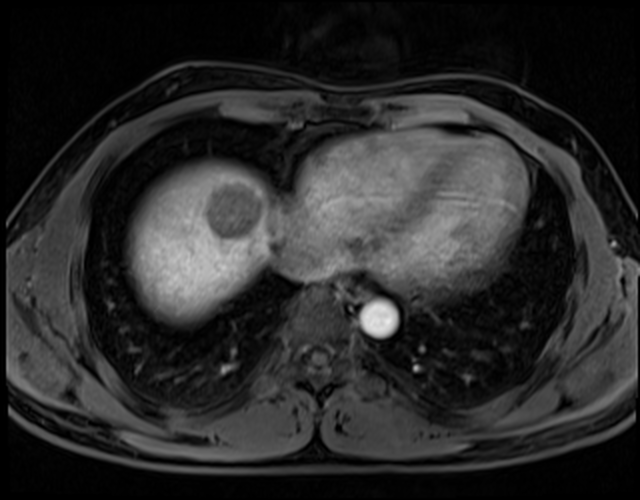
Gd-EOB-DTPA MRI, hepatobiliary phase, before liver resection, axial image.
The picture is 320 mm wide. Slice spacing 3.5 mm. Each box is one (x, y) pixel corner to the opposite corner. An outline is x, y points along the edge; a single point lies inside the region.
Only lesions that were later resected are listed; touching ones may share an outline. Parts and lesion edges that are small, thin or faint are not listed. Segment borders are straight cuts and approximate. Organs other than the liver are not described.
{"Couinaud segment IV": "outline 224,170 233,170 234,172 239,172 240,174 247,176 250,180 253,180 253,183 263,192 263,197 265,198 265,209 263,210 263,213 250,201 250,198 236,185 236,182", "Couinaud segment VII": "outline 164,276 243,276 243,279 231,291 203,309 176,313 158,305 144,285 144,278", "Couinaud segment VIII": "outline 198,168 223,170 263,214 267,242 263,261 245,275 142,277 136,269 136,232 148,202 164,184", "liver lesion": "(204, 180) to (263, 241); located in Couinaud segment VIII; longest diameter 32 mm here; hypointense to the surrounding liver"}